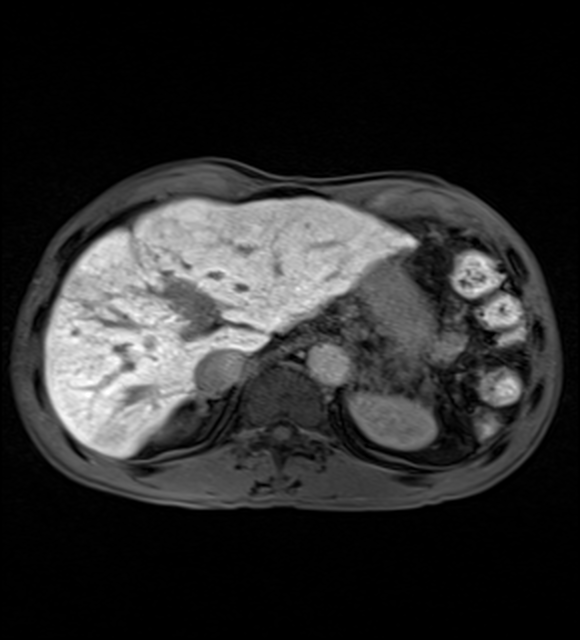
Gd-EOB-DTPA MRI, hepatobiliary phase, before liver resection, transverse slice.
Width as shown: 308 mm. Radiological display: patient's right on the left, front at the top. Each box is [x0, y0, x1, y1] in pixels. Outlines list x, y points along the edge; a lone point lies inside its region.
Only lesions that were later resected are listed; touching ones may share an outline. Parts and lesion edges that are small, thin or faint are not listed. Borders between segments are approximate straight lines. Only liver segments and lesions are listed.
Segment I (caudate lobe) lies at outline 228,324 265,332 267,341 259,349 249,353 237,349 216,349 209,353 202,353 196,347 198,338 207,336 214,330. Segment II (left lateral section, superior): outline 294,198 317,198 353,208 413,241 372,263 355,285 324,301 309,317 269,333 230,323 215,297 186,281 142,219 186,200 239,206. Segment IV (left medial section) is seen at outline 140,220 147,224 187,282 178,281 169,288 169,297 185,322 181,335 62,293 68,274 90,246 116,230 133,232. Segment VII (right posterior section, superior): outline 182,380 193,380 189,395 133,453 123,457 102,453 76,439 60,419 50,397. Segment VIII (right anterior section, superior): outline 62,294 193,340 203,354 193,370 193,379 50,395 46,385 46,334 54,306.
This slice passes through no resected lesion.